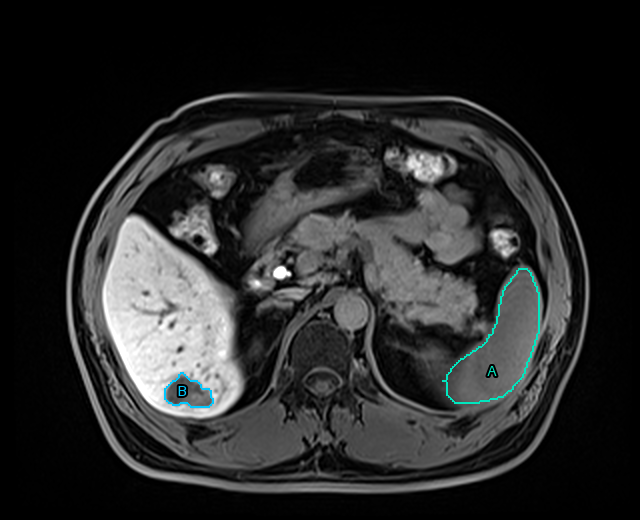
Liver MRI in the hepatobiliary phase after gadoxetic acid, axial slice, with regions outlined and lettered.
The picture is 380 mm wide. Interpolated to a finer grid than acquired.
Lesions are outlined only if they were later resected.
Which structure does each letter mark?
A: spleen
B: focal liver lesion (later resected)